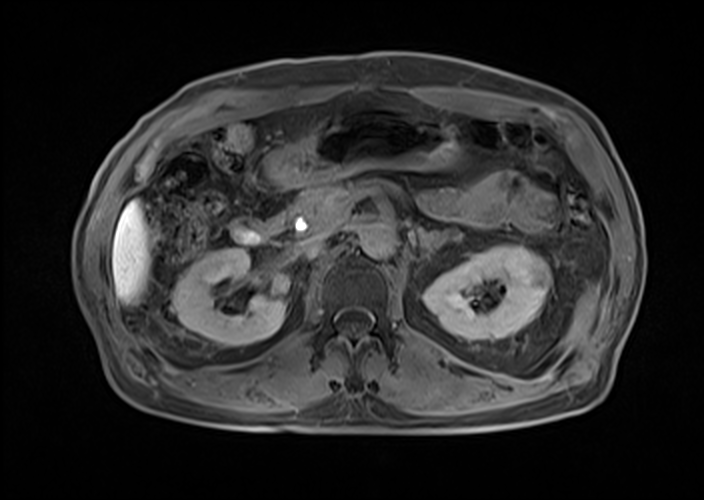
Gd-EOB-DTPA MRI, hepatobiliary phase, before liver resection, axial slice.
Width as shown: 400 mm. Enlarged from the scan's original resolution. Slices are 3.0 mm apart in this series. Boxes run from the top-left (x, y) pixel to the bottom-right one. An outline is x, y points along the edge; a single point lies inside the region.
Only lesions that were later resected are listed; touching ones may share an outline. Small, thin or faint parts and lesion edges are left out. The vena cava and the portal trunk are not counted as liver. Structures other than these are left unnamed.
The liver lies at outline 132,200 137,200 141,208 141,223 149,250 149,275 139,301 124,305 114,291 112,250 118,220. The spleen is seen at outline 588,294 593,294 595,296 593,309 591,310 589,317 585,320 585,323 574,333 574,322 576,321 576,312 578,311 578,302 580,301 580,298 583,298. Right paraspinal muscle group (erector spinae): outline 298,350 311,356 314,374 320,371 324,354 335,354 347,362 343,383 329,384 329,399 278,409 260,391 257,397 267,409 242,411 208,403 198,395 196,388 204,382 247,378. Left paraspinal muscle group (erector spinae): outline 404,348 437,360 456,380 483,380 493,395 473,409 455,413 418,411 380,401 378,384 366,383 362,375 362,362 370,356 385,356 393,376 398,371 396,358.